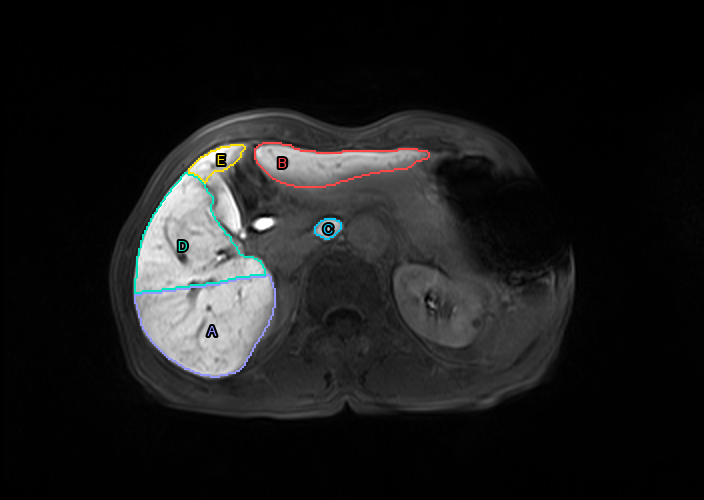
Gadoxetic acid (Gd-EOB-DTPA) enhanced liver MRI, hepatobiliary phase, axial slice, with lettered outlines.
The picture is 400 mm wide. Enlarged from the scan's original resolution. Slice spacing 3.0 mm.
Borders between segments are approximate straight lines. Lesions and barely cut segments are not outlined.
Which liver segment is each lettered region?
A: segment VI
B: segment III
C: segment I
D: segment V
E: segment IV